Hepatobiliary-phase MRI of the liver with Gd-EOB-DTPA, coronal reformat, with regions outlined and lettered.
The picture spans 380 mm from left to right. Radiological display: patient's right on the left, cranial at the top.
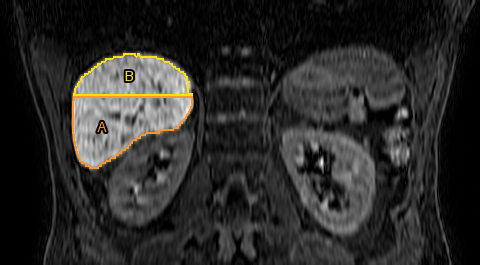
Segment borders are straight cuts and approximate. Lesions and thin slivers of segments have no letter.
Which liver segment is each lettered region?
A: Couinaud segment VI
B: Couinaud segment VII